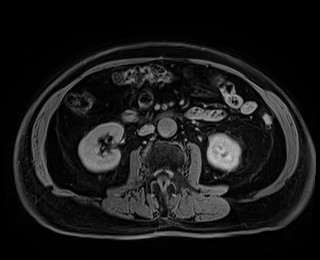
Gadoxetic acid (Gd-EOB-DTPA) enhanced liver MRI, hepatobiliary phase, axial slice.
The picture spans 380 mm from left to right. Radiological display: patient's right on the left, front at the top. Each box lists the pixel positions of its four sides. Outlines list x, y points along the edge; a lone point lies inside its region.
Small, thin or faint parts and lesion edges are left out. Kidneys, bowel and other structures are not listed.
The right back muscle group (paraspinal) lies at left=102, top=188, right=158, bottom=218. Left back muscle group (paraspinal): left=168, top=192, right=228, bottom=221.